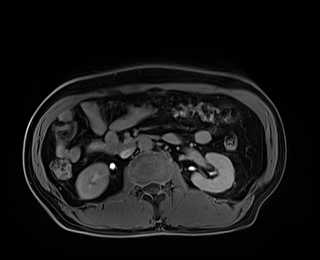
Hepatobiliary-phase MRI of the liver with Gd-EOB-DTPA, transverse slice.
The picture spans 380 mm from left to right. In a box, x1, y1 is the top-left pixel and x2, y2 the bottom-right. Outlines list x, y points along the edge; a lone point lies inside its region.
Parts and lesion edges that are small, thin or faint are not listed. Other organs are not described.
Anatomy and findings:
- Right paraspinal musculature: x1=86 y1=201 x2=151 y2=228
- Left paraspinal musculature: x1=159 y1=194 x2=232 y2=226